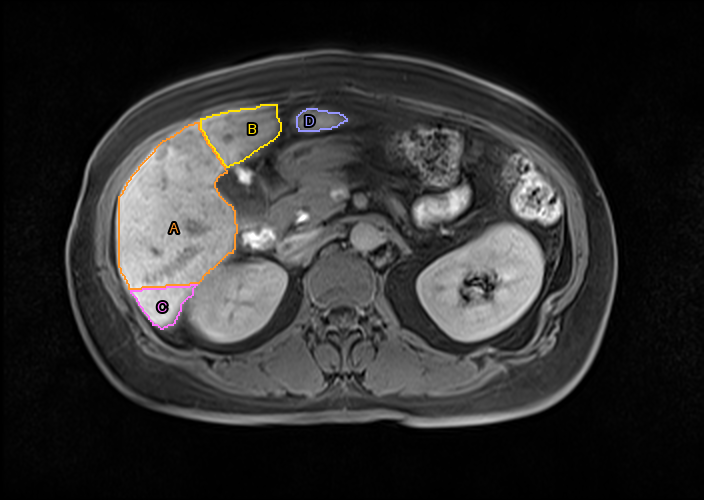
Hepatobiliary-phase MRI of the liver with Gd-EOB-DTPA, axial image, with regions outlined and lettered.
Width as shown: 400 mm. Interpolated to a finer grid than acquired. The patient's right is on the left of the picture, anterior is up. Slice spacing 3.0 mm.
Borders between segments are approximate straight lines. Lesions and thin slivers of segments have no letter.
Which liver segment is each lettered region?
A: segment 5
B: segment 4
C: segment 6
D: segment 3